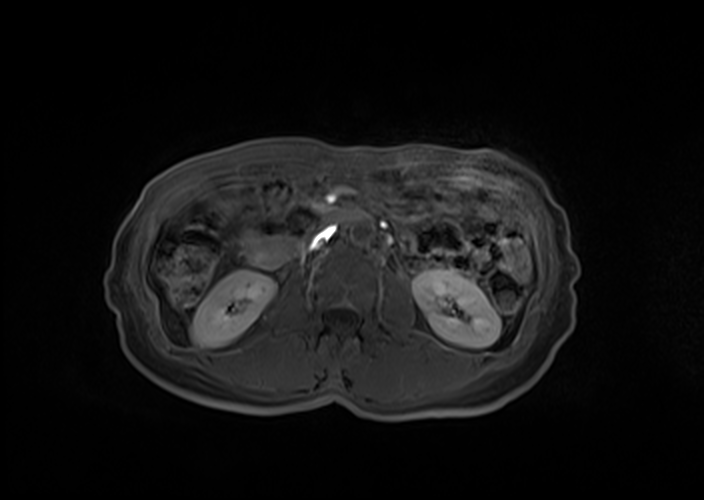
Liver MRI in the hepatobiliary phase after gadoxetic acid, transverse slice.
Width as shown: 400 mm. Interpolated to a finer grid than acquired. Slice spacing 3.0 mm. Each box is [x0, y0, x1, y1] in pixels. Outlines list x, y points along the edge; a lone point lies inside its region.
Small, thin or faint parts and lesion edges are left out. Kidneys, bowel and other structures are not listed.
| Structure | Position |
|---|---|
| right paraspinal muscle group (erector spinae) | (286, 364) |
| left paraspinal muscle group (erector spinae) | [344, 344, 477, 401] |